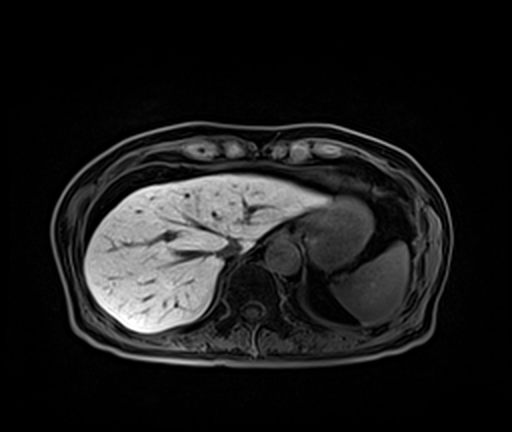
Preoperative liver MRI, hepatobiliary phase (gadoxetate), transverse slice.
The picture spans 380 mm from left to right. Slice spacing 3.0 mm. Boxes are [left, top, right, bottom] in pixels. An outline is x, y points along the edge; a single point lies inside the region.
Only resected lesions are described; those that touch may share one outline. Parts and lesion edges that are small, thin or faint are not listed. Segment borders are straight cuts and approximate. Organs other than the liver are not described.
Segment I (caudate lobe) occupies [236, 236, 255, 251]. Segment II (left lateral section, superior) occupies [216, 174, 327, 239]. Segment IV (left medial section) occupies outline 202,176 215,176 231,237 224,237 221,233 206,227 155,191 148,189 150,186 183,182. Segment VII (right posterior section, superior): [84, 254, 221, 331]. Segment VIII (right anterior section, superior): outline 142,188 155,192 190,218 221,234 227,243 215,253 88,253 90,240 100,222 124,198.
No resected lesion lies on this slice.